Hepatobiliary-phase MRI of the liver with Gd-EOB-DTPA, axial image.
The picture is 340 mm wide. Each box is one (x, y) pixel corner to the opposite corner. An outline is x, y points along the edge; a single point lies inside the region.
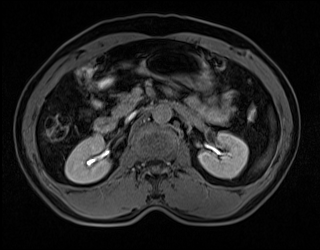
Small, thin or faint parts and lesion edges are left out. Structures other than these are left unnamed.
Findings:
- Right paraspinal musculature: (69, 178) to (153, 217)
- Left paraspinal musculature: (160, 177) to (240, 216)